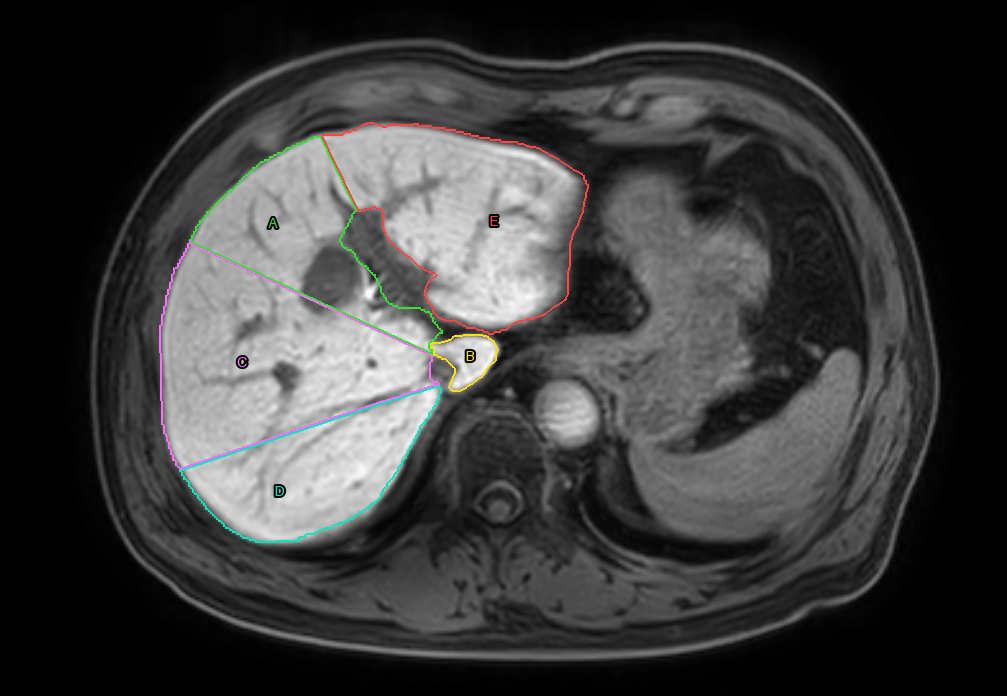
Gd-EOB-DTPA MRI, hepatobiliary phase, before liver resection, axial slice, with lettered outlines.
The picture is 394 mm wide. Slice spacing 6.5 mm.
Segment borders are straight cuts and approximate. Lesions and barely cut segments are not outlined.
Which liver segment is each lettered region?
A: segment IV (left medial section)
B: segment I (caudate lobe)
C: segment VIII (right anterior section, superior)
D: segment VII (right posterior section, superior)
E: segment III (left lateral section, inferior)